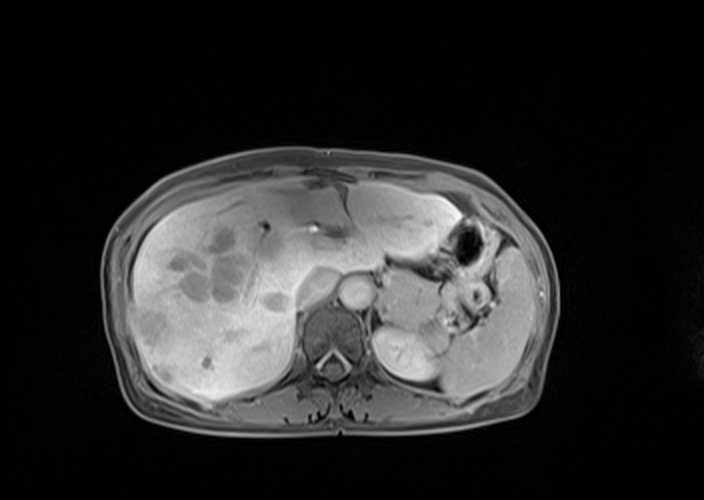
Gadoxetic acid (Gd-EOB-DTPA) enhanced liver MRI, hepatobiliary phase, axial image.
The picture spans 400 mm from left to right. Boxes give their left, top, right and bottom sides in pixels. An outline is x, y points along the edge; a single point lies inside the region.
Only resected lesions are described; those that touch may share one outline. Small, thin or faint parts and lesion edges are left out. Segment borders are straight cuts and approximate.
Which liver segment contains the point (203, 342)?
Segment VII.
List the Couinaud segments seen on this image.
Segments I, III, IV, VII and VIII.
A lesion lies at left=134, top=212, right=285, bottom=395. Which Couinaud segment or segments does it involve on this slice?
Segment VII, extending into segment VIII.
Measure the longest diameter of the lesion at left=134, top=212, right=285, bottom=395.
About 106 mm.